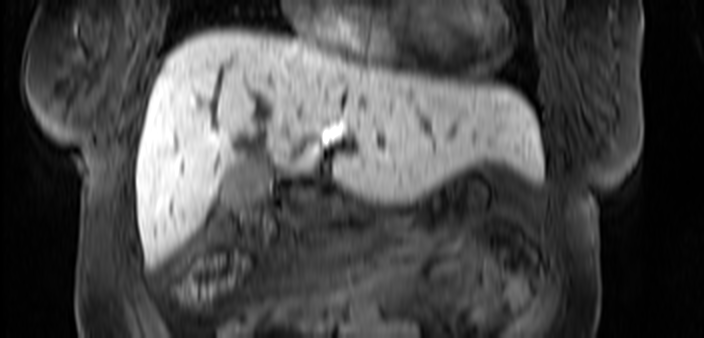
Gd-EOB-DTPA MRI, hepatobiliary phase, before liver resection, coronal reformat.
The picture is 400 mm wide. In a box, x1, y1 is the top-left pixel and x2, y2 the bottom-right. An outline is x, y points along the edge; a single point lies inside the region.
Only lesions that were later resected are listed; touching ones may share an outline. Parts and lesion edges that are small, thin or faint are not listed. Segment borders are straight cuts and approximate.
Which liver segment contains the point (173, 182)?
S5.
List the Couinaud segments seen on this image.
S2, S3, S4, S5 and S8.
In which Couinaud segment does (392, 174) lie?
S3.
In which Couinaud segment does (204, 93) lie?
S8.